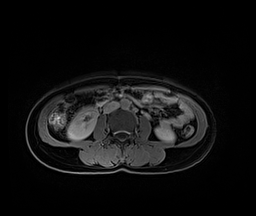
Gd-EOB-DTPA MRI, hepatobiliary phase, before liver resection, transverse slice.
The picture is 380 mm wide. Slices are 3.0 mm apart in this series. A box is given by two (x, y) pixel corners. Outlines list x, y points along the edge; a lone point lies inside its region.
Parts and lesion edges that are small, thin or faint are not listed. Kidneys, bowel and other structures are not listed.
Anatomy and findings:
- Right paraspinal musculature: outline (87, 144) (96, 144) (101, 148) (106, 148) (110, 145) (114, 145) (119, 148) (120, 154) (117, 162) (113, 162) (112, 165) (108, 166) (102, 165) (97, 162) (90, 164) (85, 163) (80, 158) (79, 152)
- Left paraspinal musculature: outline (128, 146) (148, 146) (160, 148) (164, 150) (165, 157) (162, 161) (155, 164) (152, 164) (150, 162) (143, 165) (133, 164) (132, 162) (128, 161) (128, 156) (126, 154) (126, 149)